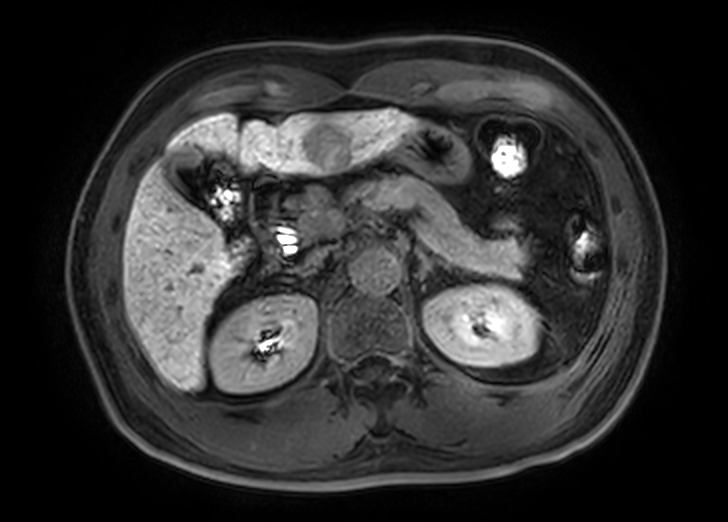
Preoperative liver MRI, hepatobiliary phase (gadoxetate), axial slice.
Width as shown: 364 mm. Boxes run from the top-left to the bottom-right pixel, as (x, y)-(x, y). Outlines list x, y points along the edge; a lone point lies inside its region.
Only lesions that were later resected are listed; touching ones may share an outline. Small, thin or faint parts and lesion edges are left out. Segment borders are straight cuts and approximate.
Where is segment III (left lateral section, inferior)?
Outline (384, 108) (407, 114) (415, 120) (415, 127) (377, 155) (333, 173) (280, 171) (261, 161) (246, 159) (242, 151) (240, 136) (252, 122) (279, 126) (298, 114).
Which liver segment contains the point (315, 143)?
Segment III (left lateral section, inferior).
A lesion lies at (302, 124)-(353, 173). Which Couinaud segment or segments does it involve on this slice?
Segment III.
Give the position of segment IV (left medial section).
Outline (220, 114) (233, 116) (235, 129) (241, 142) (241, 151) (245, 157) (239, 153) (206, 149) (197, 143) (174, 143) (174, 140) (186, 128) (200, 120).
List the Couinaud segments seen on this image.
Segments III, IV, V and VI.
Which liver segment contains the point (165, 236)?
Segment V (right anterior section, inferior).